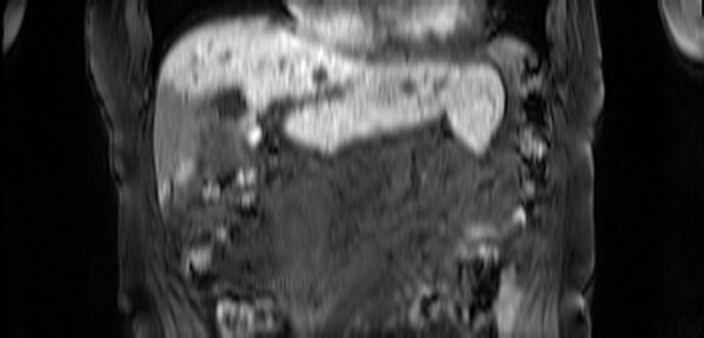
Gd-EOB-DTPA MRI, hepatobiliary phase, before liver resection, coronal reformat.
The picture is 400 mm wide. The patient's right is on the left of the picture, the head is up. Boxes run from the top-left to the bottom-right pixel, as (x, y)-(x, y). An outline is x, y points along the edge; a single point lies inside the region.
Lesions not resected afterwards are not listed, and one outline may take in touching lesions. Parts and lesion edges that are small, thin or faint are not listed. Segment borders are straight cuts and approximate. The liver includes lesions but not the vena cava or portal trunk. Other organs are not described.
{"liver": "outline (227, 16) (262, 16) (361, 63) (490, 63) (503, 85) (501, 120) (482, 152) (444, 110) (330, 151) (282, 125) (312, 104) (287, 94) (244, 131) (201, 131) (189, 172) (161, 184) (162, 64) (195, 26)", "hepatic lesion": "(210, 90)-(247, 126); located in Couinaud segment VIII; 24 mm across on this slice; hypointense to the surrounding liver"}